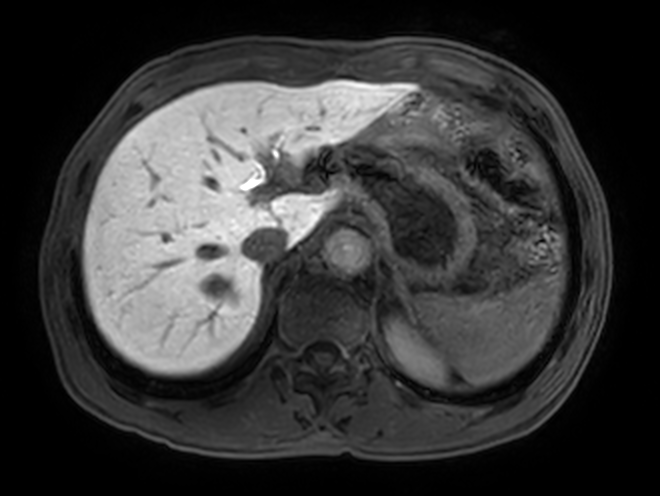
Gadoxetic acid (Gd-EOB-DTPA) enhanced liver MRI, hepatobiliary phase, axial slice.
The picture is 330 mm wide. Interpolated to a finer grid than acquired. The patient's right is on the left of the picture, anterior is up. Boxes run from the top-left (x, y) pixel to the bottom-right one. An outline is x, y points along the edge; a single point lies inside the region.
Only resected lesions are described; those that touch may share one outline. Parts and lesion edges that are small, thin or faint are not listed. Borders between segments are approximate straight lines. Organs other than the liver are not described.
S1 is seen at (295, 214). S3 lies at (296, 120). S4 lies at (212, 130). S7: (181, 314). S8 is seen at (147, 204). The lesion lies at (198, 274) to (239, 307), lying in S7, measuring 24 mm on this slice, hypointense relative to the liver.